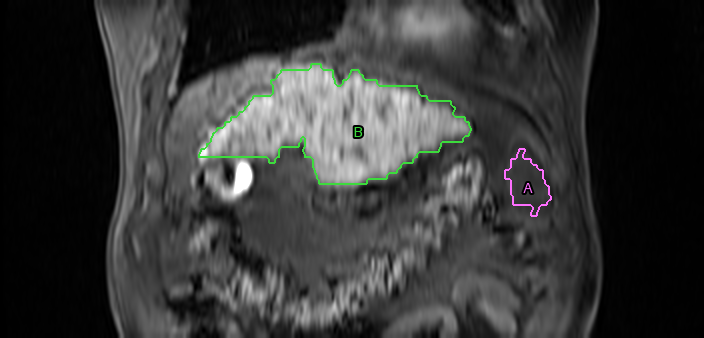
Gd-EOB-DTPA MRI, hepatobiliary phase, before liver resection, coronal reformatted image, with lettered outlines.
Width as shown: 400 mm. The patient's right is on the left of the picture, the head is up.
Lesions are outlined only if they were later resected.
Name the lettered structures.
A: spleen
B: liver